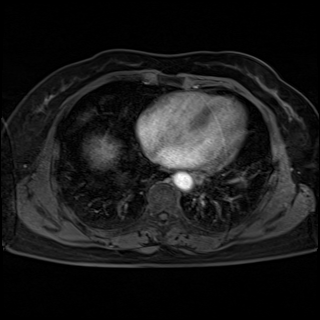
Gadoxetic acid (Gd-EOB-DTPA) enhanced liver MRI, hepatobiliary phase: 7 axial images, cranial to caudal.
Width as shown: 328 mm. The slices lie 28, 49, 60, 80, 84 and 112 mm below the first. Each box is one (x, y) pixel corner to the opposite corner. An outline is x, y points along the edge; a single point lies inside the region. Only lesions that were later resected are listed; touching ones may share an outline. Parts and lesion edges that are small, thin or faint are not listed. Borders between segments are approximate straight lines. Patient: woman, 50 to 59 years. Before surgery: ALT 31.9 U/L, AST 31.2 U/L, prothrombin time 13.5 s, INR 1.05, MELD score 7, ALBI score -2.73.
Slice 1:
Cuts segment VIII.
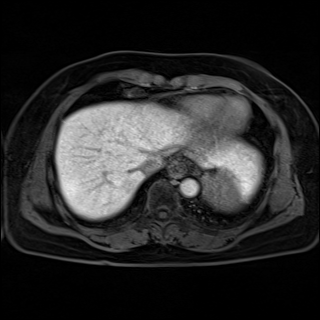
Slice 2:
Cuts segments II, IV, VII and VIII.
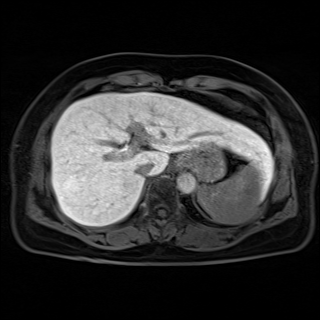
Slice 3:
Cuts segments I, II, IV, VII and VIII.
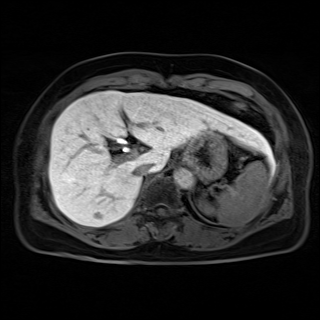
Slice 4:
Cuts segments I, III, IV, V and VI. Liver lesion at (92, 211) to (102, 221), located in segment VI, 12 mm across on this slice, darker than the surrounding parenchyma.
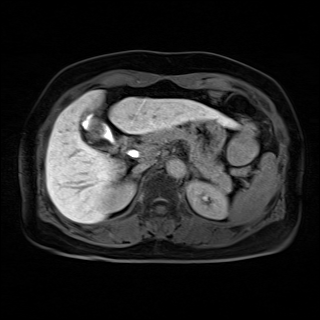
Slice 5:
Cuts segments III, IV, V and VI.
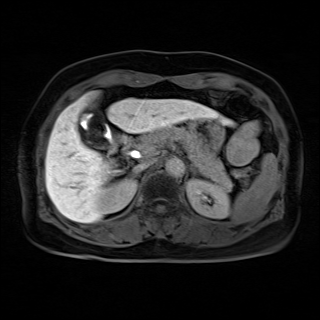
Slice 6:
Cuts segments III, IV, V and VI.
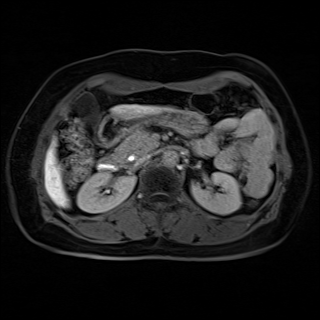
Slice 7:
Cuts the liver.
Overall: liver lesion in segment VI, up to 12 mm across; later resected. Histology of the resected specimen: hepatocellular carcinoma. Non-tumoral liver on pathology: fibrosis or cirrhosis.
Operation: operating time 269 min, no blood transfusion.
No post-hepatectomy liver failure of grade B or C was recorded.